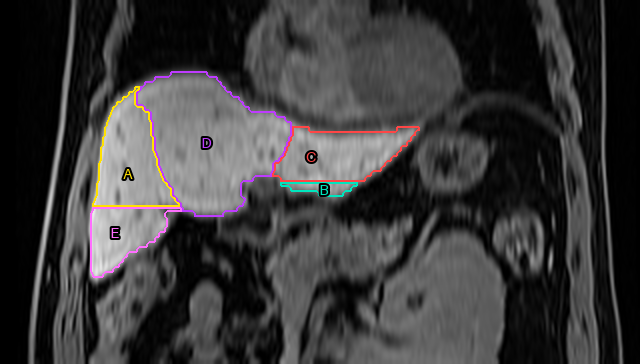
Liver MRI in the hepatobiliary phase after gadoxetic acid, coronal reformatted image, with regions outlined and lettered.
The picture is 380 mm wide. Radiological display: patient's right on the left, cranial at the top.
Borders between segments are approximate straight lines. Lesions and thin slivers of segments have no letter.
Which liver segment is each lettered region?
A: S8
B: S3
C: S2
D: S4
E: S5